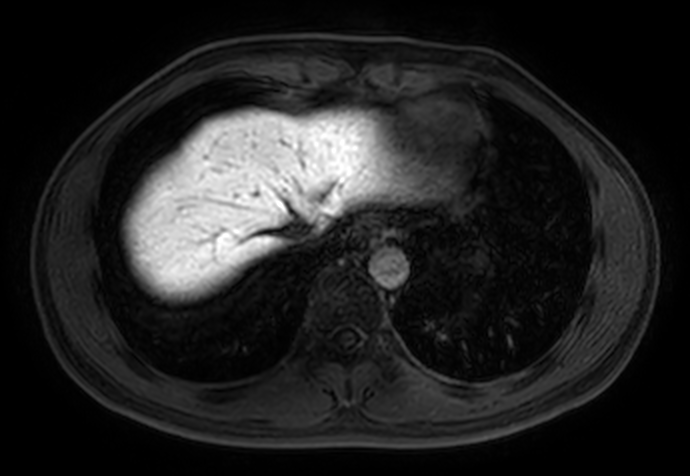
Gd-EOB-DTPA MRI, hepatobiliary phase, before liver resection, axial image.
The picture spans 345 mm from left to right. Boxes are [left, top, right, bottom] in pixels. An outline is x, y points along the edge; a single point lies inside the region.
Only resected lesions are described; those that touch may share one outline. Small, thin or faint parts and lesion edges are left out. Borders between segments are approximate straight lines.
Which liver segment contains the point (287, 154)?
Segment IV.
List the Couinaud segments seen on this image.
Segments II, IV, VII and VIII.